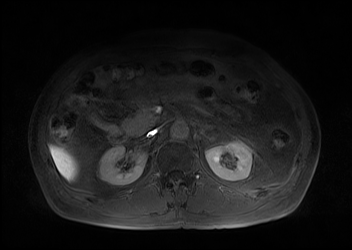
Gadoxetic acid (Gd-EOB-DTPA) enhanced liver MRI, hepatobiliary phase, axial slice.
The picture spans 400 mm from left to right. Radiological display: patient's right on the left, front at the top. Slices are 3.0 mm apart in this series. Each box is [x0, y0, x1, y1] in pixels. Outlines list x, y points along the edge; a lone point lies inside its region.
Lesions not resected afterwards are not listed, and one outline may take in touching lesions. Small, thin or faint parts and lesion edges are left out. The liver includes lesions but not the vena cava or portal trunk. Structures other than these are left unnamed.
The liver is seen at outline 50,145 54,145 62,149 74,159 78,166 78,175 74,180 67,179 61,173 50,150. Right paraspinal musculature: (146, 201). The left paraspinal musculature occupies outline 199,185 214,187 222,194 236,192 245,195 252,200 253,204 239,212 228,214 187,211 185,209 187,206 179,200 179,191 185,190 190,196 193,196 194,188.
This slice passes through no resected lesion.